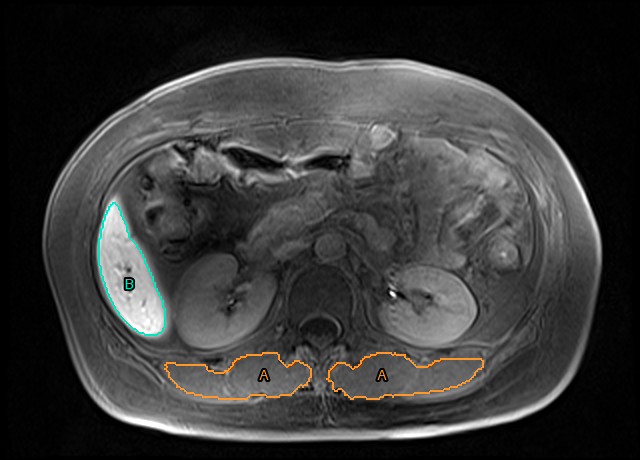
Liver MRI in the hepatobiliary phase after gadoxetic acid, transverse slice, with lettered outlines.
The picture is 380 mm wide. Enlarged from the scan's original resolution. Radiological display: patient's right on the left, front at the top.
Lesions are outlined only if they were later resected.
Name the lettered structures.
A: paraspinal muscle group
B: liver